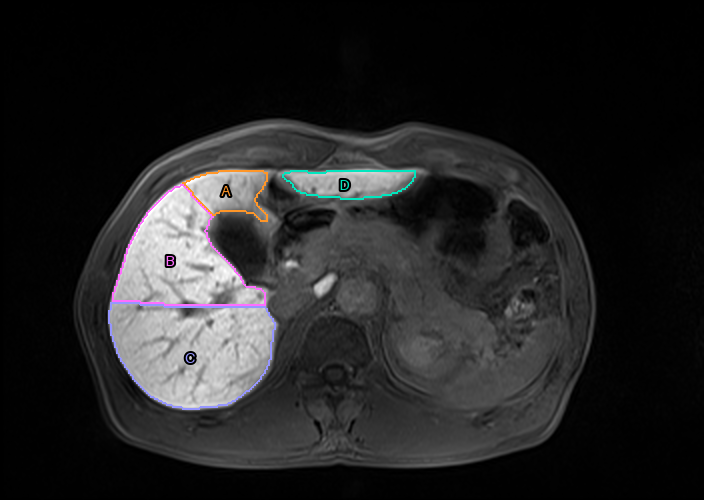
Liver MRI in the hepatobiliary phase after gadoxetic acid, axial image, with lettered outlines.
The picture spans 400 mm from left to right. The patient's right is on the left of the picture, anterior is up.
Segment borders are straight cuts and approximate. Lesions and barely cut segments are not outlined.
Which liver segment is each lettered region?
A: segment IV
B: segment V
C: segment VI
D: segment III